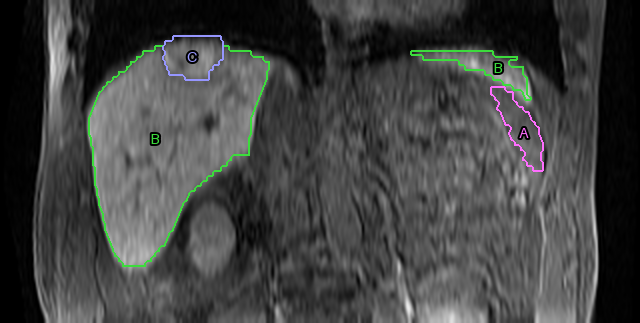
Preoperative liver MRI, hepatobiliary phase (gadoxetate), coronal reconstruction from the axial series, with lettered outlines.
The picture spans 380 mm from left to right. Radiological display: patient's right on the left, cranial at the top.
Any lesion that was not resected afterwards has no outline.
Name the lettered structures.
A: spleen
B: liver
C: liver lesion (later resected)